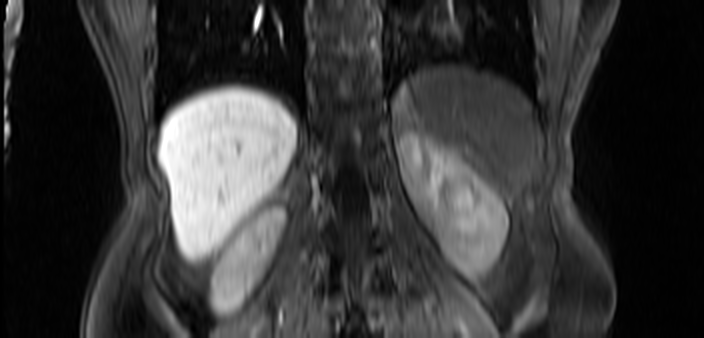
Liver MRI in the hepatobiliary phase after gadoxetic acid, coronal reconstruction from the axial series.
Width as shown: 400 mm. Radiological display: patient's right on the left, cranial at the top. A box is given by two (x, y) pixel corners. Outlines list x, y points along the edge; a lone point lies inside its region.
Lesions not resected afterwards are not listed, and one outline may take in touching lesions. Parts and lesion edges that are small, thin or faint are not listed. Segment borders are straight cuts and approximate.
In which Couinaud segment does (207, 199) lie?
S6.
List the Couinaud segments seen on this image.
S6 and S7.
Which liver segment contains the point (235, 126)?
S7.